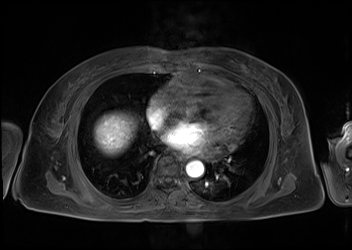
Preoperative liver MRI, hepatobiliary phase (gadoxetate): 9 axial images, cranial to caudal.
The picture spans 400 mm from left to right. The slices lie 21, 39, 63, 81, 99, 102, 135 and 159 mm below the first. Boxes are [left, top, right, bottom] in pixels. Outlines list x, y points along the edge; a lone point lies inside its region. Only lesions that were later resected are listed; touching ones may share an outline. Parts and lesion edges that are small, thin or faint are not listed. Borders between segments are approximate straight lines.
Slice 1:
Cuts segments IV, VII and VIII.
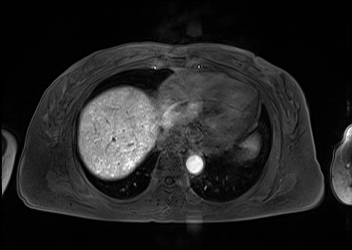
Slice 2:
Cuts segments IV, VII and VIII.
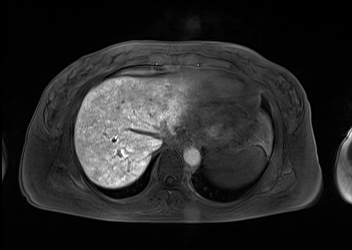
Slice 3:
Cuts segments II, IV, VII and VIII.
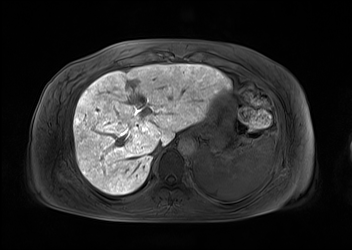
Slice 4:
Cuts segments I, II, IV, VII and VIII.
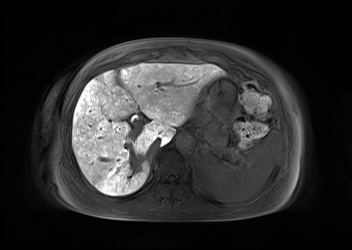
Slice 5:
Cuts segments I, III, IV, V and VI.
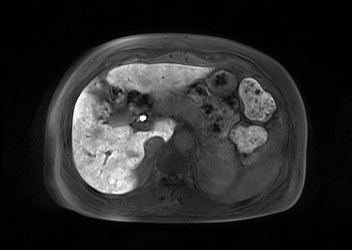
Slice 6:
Cuts segments I, III, IV, V and VI. Focal liver lesion at [128, 148, 138, 157], located in segment VI, longest diameter 13 mm here, hypointense relative to the liver.
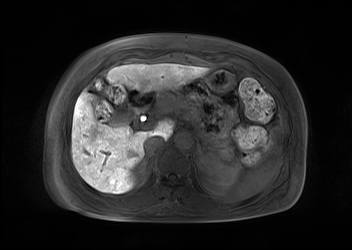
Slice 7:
Cuts segments I, III, V and VI. Focal liver lesion at [127, 148, 138, 157], in segment VI, measuring 14 mm on this slice, hypointense relative to the liver.
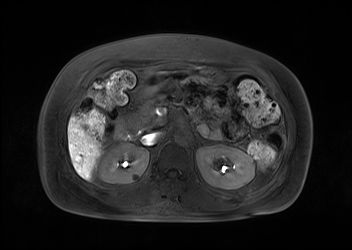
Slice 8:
Cuts the liver.
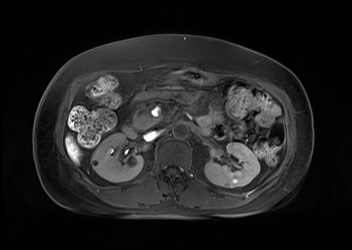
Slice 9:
Cuts the liver.
Overall: focal liver lesion in segment VI, up to 14 mm across; later resected. Pathology result on record: hepatic metastasis.